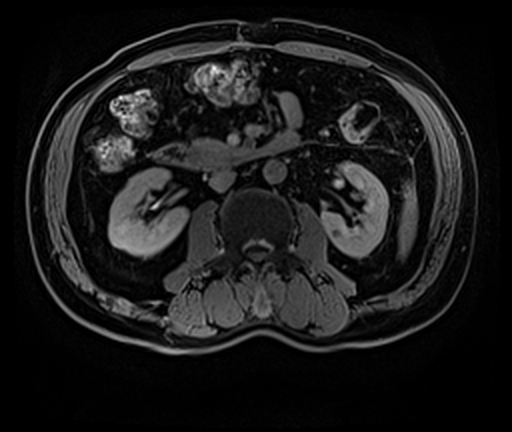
Preoperative liver MRI, hepatobiliary phase (gadoxetate), axial slice.
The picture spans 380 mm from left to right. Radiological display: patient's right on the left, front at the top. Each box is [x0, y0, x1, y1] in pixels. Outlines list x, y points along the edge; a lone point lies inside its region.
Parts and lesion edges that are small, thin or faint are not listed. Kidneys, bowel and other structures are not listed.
{"spleen": "[398, 184, 417, 249]"}